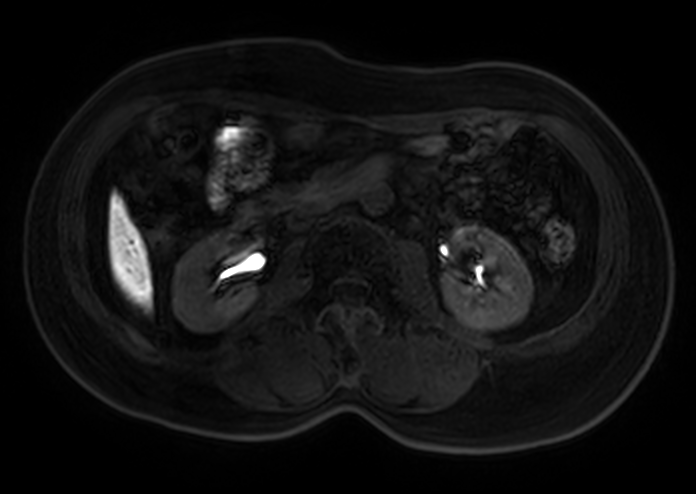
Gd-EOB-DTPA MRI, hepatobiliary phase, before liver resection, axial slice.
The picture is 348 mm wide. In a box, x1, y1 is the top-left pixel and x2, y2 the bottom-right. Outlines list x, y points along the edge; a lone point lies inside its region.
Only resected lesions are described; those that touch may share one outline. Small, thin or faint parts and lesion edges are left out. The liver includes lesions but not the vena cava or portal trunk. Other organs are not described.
On this slice:
- Liver: outline 112,190 121,200 123,211 141,238 141,245 145,250 151,305 155,319 146,317 130,303 112,273 108,257 108,220 110,219
- Right paraspinal muscle group: x1=212 y1=316 x2=333 y2=409
- Left paraspinal muscle group: x1=358 y1=328 x2=477 y2=407